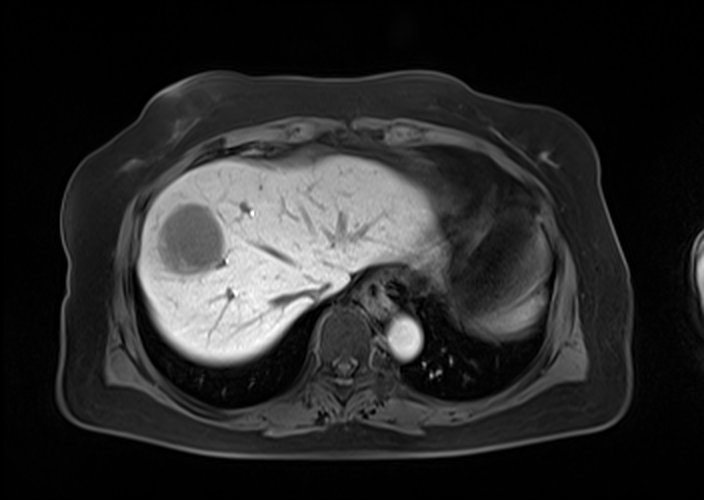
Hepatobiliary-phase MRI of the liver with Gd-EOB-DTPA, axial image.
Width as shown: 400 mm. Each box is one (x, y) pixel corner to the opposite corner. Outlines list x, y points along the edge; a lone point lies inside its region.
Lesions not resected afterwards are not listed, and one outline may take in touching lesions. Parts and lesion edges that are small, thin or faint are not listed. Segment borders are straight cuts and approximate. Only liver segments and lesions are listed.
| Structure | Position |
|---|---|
| segment 1 | outline 318,264 327,264 345,270 349,274 349,281 339,291 333,293 330,293 325,287 312,285 310,272 |
| segment 2 | outline 332,156 349,156 379,164 425,194 441,244 441,261 435,267 418,267 403,259 390,259 368,263 348,273 341,267 320,261 298,168 |
| segment 4 | outline 222,160 252,166 291,166 299,170 303,203 321,262 309,275 164,193 184,174 |
| segment 7 | outline 298,296 307,298 305,309 269,345 243,359 198,359 168,339 |
| segment 8 | outline 162,192 299,268 309,276 311,287 297,297 166,337 154,319 138,273 144,224 |
| lesion | outline 186,202 207,204 215,212 225,232 225,255 205,273 178,277 158,263 156,238 160,222 165,222 176,206; lying in segment 8; longest diameter 45 mm here; hypointense relative to the liver |